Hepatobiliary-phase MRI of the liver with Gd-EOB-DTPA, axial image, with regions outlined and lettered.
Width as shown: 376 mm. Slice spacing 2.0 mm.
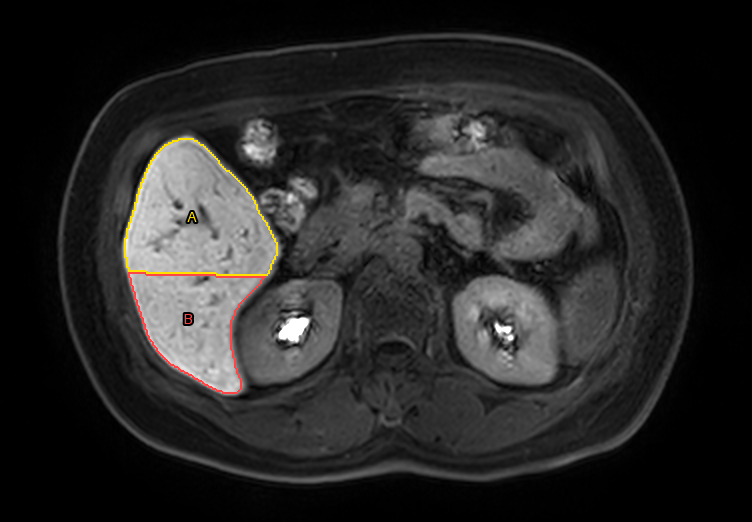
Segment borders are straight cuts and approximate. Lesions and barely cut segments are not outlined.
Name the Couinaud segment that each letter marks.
A: segment V
B: segment VI